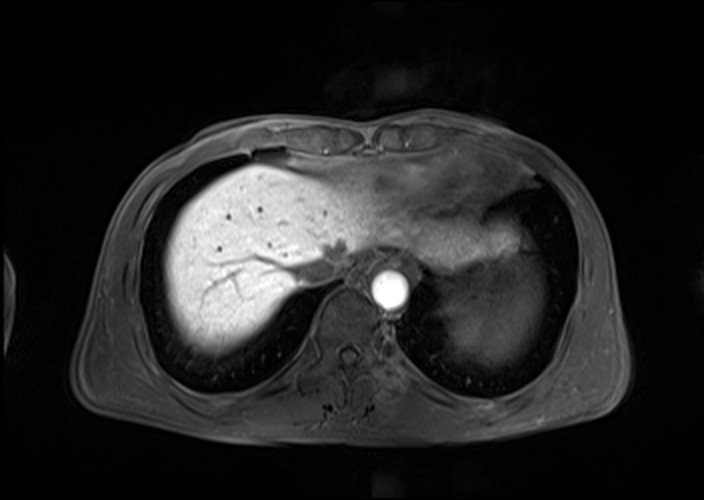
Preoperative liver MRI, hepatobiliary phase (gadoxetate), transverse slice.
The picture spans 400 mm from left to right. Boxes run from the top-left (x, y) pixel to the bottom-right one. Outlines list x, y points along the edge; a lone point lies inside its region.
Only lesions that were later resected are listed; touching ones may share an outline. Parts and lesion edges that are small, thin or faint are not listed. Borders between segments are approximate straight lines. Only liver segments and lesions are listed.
Segment II: outline 346,190 363,192 378,216 405,216 412,222 431,220 438,224 473,220 490,232 515,234 519,236 517,253 472,261 459,269 434,265 397,245 368,245 342,253 348,231. Segment IV lies at outline 270,166 309,174 345,192 347,231 339,255 333,259 320,257. Segment VII occupies outline 166,268 291,276 297,287 288,291 277,309 241,341 229,347 204,347 176,317 170,301. Segment VIII: outline 246,164 269,164 321,259 292,267 291,275 166,267 170,232 186,202 212,180.
No lesion that was later resected is cut by this slice.